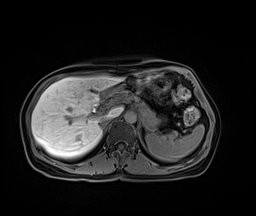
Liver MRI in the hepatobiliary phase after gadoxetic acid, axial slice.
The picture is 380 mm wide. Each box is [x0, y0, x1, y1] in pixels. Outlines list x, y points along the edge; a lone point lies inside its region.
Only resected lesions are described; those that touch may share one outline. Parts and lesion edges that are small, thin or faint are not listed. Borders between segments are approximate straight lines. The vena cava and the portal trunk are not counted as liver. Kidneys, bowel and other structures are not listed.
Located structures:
- Liver: [32, 76, 123, 156] and [106, 107, 122, 117]
- Spleen: [145, 125, 204, 159]